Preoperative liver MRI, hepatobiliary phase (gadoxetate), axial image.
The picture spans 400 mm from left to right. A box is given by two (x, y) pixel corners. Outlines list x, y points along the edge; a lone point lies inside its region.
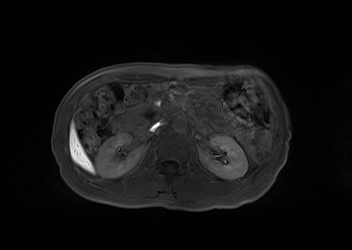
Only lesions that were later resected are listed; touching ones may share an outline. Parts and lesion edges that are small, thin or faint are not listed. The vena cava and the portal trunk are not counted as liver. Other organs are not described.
The liver is seen at outline (71, 125) (73, 125) (74, 130) (76, 132) (77, 138) (80, 142) (82, 149) (84, 150) (86, 156) (93, 166) (94, 173) (91, 173) (86, 169) (85, 169) (81, 165) (78, 164) (71, 156) (71, 152) (70, 151) (70, 126). The right paraspinal muscle group is seen at (144, 185). Left paraspinal muscle group: outline (190, 177) (200, 177) (205, 179) (209, 183) (214, 184) (235, 184) (237, 186) (237, 189) (230, 194) (213, 197) (206, 200) (191, 200) (179, 198) (177, 192) (172, 187) (172, 181) (175, 178) (182, 178) (187, 180).
This slice passes through no resected lesion.